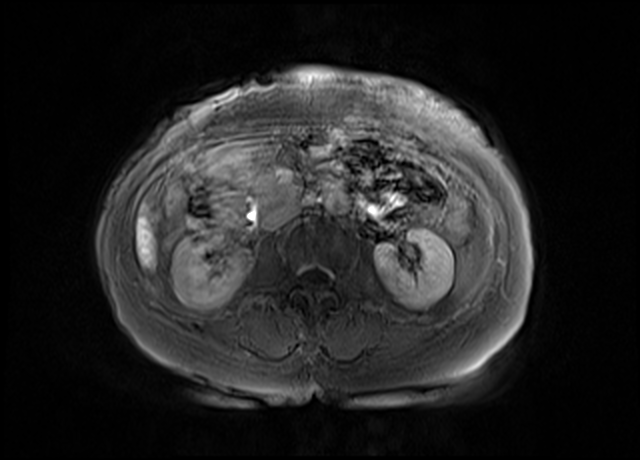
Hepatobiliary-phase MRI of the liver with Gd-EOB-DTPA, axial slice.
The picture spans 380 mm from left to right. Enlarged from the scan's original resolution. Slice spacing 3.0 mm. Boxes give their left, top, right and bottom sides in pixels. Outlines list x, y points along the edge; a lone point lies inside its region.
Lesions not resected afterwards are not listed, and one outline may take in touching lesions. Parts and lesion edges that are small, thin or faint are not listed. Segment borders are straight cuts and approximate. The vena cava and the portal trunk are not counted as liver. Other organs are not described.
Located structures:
- Liver: (143, 237)
- Spleen: left=452, top=224, right=487, bottom=301
- Right paraspinal musculature: (258, 333)
- Left paraspinal musculature: left=322, top=314, right=429, bottom=363